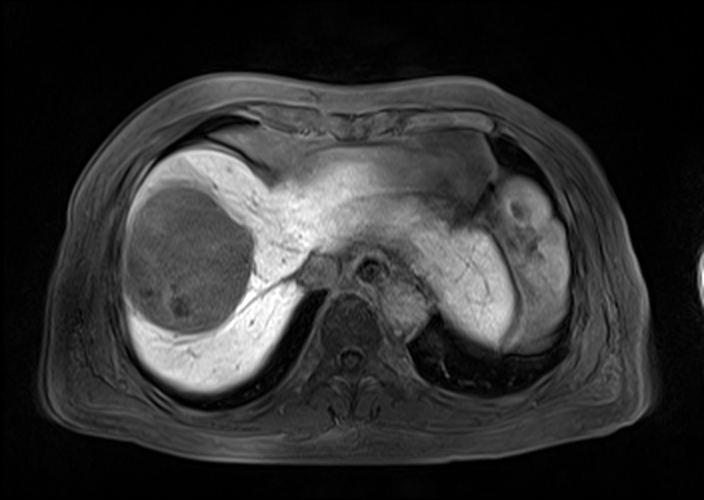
Gadoxetic acid (Gd-EOB-DTPA) enhanced liver MRI, hepatobiliary phase, axial slice.
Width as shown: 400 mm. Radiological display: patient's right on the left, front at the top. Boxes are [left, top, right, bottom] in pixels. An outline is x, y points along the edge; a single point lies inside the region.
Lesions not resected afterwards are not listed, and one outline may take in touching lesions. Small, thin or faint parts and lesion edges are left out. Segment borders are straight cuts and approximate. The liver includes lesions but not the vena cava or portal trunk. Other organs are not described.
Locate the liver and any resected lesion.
The liver lies at outline 192,150 231,156 268,188 363,164 390,200 413,196 452,230 483,230 511,280 507,327 487,343 468,339 444,315 410,242 364,229 312,247 289,274 301,293 249,375 209,391 160,375 138,353 128,325 126,218 144,180. The lesion lies at [122, 180, 253, 333], lying in segment VIII with extension into segment VII, measuring 90 mm on this slice, darker than the surrounding parenchyma.